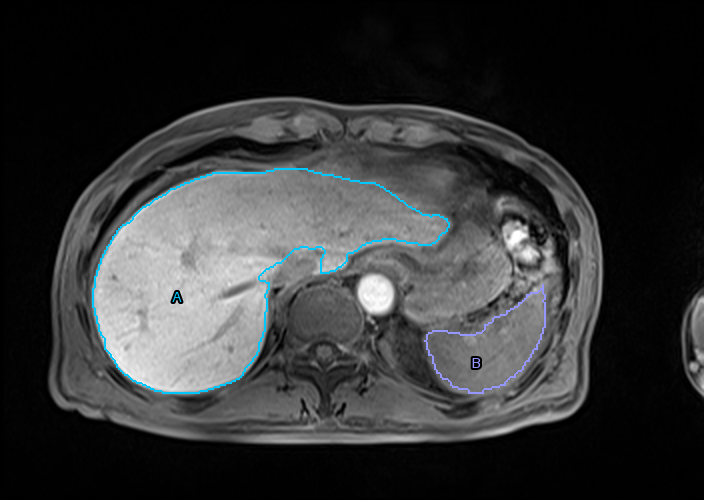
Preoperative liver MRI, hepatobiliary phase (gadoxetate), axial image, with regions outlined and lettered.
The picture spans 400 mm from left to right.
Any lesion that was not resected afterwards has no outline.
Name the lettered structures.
A: liver
B: spleen